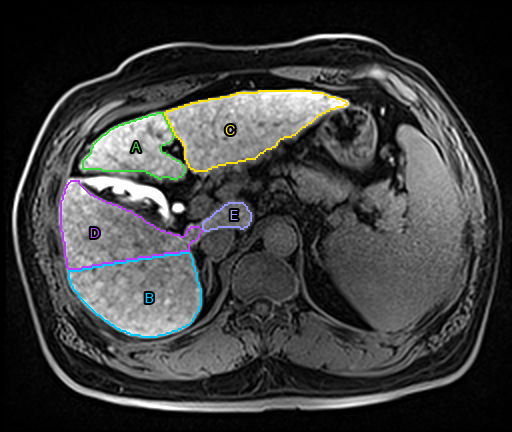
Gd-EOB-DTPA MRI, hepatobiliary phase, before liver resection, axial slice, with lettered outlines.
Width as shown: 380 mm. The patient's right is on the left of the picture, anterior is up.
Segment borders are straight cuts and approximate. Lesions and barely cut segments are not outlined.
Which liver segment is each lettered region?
A: segment 4
B: segment 6
C: segment 3
D: segment 5
E: segment 1